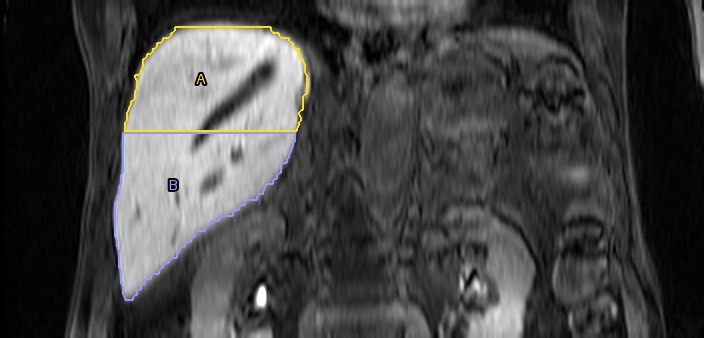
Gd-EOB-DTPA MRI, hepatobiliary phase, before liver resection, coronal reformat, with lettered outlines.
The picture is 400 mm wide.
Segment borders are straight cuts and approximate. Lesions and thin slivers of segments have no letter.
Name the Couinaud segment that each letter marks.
A: S7
B: S6